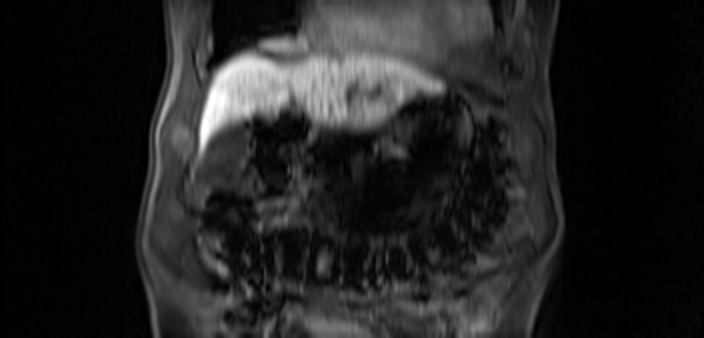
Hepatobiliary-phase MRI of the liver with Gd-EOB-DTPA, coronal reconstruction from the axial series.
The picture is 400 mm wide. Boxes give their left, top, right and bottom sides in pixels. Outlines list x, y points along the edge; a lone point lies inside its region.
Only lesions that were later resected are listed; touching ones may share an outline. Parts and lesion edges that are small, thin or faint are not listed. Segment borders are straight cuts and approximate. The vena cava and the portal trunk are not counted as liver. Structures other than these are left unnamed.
The liver is seen at outline (251, 42) (267, 48) (273, 63) (302, 63) (309, 53) (396, 58) (427, 79) (438, 79) (441, 88) (407, 99) (387, 120) (373, 120) (370, 126) (325, 126) (304, 105) (255, 110) (247, 120) (233, 120) (215, 131) (200, 151) (200, 112) (210, 80) (223, 58).
No lesion that was later resected is cut by this slice.